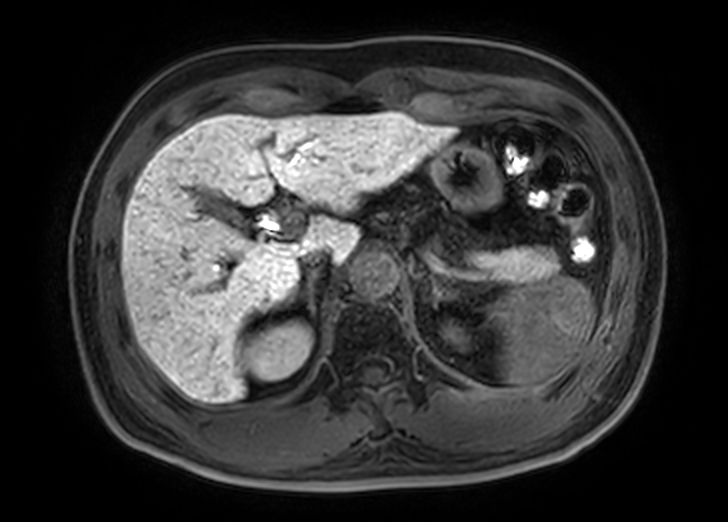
Preoperative liver MRI, hepatobiliary phase (gadoxetate), transverse slice.
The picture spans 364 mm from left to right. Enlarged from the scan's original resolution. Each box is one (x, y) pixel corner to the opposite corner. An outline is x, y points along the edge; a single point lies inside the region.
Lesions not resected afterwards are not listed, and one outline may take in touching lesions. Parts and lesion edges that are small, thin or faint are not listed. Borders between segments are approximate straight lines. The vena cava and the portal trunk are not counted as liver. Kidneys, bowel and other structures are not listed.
The liver is seen at outline 382,112 451,135 343,211 288,189 269,167 271,191 255,203 191,188 202,216 254,244 297,246 320,214 351,222 359,239 343,261 298,251 291,289 245,314 233,344 239,397 182,391 140,345 124,291 124,216 144,168 218,116. The spleen lies at outline 556,280 579,282 589,294 589,333 579,342 577,351 553,373 535,381 512,381 506,373 506,360 502,359 502,336 490,310 508,294 543,288.